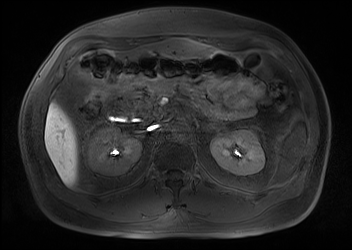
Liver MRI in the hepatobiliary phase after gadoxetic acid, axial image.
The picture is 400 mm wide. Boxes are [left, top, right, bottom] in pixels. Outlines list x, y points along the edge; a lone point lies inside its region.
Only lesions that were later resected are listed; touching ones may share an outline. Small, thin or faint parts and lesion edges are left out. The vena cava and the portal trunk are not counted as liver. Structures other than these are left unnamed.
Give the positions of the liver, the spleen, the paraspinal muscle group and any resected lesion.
The liver is seen at outline 52,101 55,101 64,109 72,127 76,150 76,176 72,183 66,183 63,180 46,146 46,117. The spleen is seen at outline 296,126 301,126 305,130 304,143 301,146 301,151 296,159 295,164 289,169 288,172 281,174 279,173 279,162 283,152 283,147 286,138. The right paraspinal muscle group occupies outline 149,184 152,184 156,192 168,190 172,195 170,204 165,206 165,211 160,215 151,218 114,217 104,214 97,206 111,196 119,195 131,189 137,188 140,190. Left paraspinal muscle group: outline 201,182 205,187 213,188 222,195 228,194 243,201 251,202 253,205 251,214 235,219 224,219 202,216 187,209 187,205 182,203 179,199 181,189 187,188 195,194.